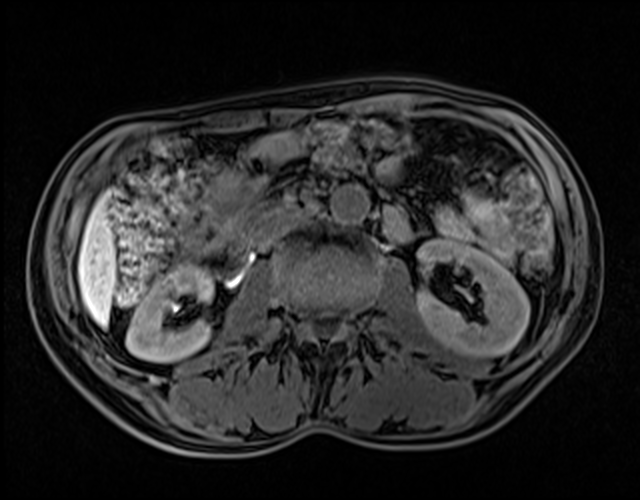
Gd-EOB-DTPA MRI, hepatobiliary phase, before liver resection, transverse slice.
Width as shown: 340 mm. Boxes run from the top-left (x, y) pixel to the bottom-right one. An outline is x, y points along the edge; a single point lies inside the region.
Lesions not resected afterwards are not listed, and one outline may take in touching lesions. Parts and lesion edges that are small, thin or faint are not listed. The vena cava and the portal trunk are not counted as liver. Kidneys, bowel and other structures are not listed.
Liver: (80, 194) to (113, 329). The right back muscle group (paraspinal) lies at (168, 364) to (309, 431). The left back muscle group (paraspinal) is seen at (332, 358) to (473, 427).